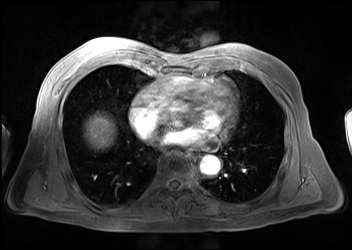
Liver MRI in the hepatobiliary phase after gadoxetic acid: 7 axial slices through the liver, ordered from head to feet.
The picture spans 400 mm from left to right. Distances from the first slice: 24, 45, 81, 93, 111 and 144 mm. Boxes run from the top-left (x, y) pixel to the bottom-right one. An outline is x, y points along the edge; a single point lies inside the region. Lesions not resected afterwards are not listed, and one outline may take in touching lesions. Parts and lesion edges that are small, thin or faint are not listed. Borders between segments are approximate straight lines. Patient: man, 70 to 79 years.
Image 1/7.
Shows segment 8.
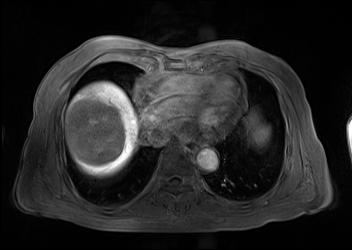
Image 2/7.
Shows segments 4, 7 and 8. Hepatic lesion at (65, 97) to (125, 166), lying in segment 8, extending into segment 7, measuring 82 mm on this slice, darker than the surrounding parenchyma.
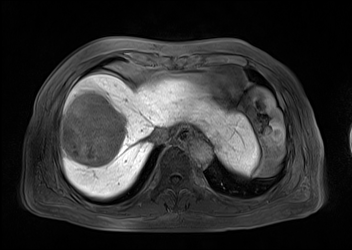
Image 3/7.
Shows segments 2, 4, 7 and 8. Hepatic lesion at (60, 91) to (126, 166), in segment 8 with extension into segment 7, 88 mm across on this slice, hypointense to the surrounding liver.
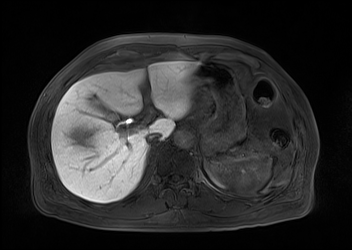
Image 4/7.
Shows segments 1, 3, 4, 5 and 6. Hepatic lesion at (69, 125) to (97, 147), lying in segment 5, 34 mm across on this slice, hypointense relative to the liver.
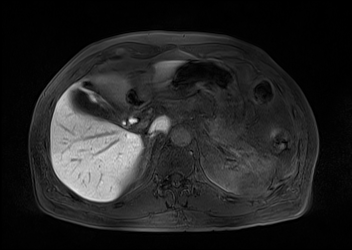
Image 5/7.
Shows segments 1, 3, 5 and 6.
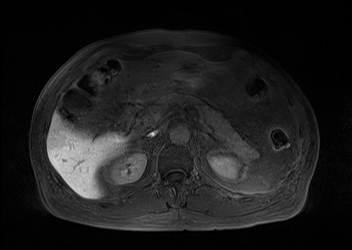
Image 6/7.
Shows segments 5 and 6.
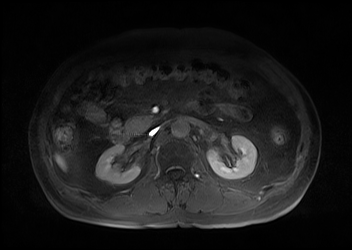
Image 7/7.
Shows the liver.
Impression: hepatic lesion in segment 8 with extension into segment 7, up to 90 mm across; later resected. Histology of the resected specimen: hepatocellular carcinoma.